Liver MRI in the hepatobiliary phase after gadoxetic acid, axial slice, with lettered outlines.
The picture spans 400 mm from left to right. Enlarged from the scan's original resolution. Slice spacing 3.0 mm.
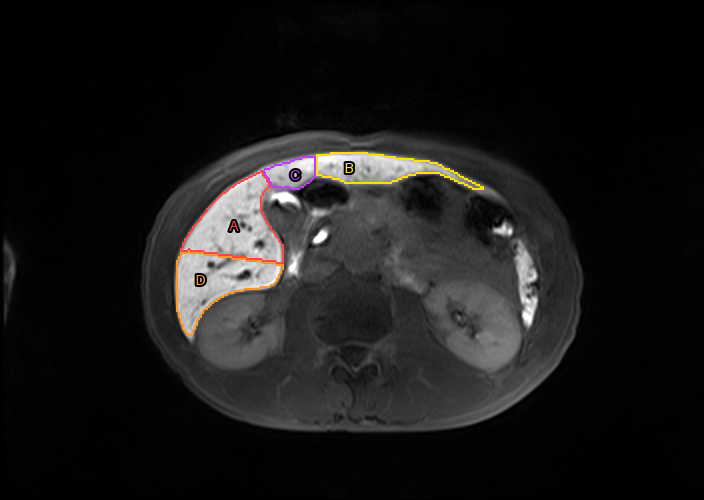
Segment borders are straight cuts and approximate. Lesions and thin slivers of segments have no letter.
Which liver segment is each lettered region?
A: S5
B: S3
C: S4
D: S6